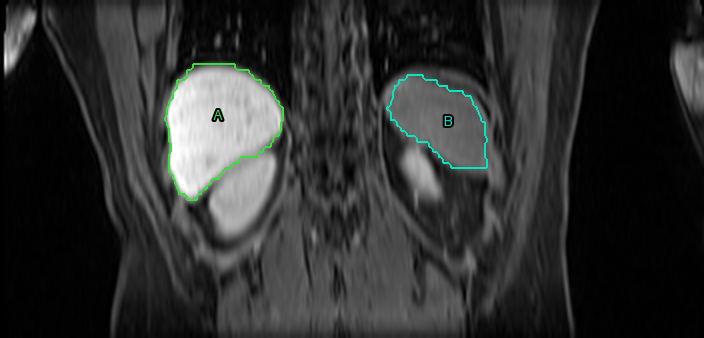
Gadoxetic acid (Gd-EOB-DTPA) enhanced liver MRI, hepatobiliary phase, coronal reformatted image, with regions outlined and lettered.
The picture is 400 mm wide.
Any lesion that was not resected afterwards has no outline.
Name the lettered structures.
A: liver
B: spleen